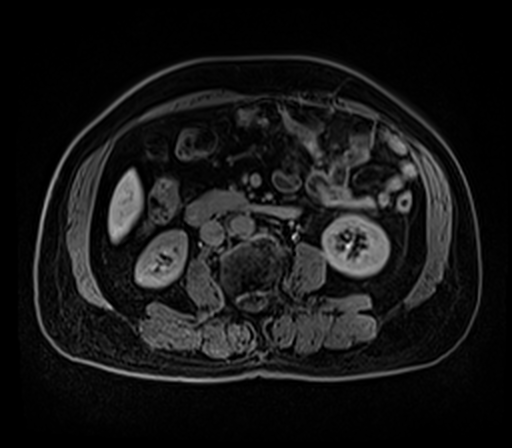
Liver MRI in the hepatobiliary phase after gadoxetic acid, axial slice.
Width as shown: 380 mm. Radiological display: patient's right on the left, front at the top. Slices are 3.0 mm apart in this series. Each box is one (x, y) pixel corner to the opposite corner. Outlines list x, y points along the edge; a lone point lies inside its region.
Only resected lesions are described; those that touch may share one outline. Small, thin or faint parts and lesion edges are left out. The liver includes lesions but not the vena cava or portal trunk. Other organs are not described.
The liver lies at outline 130,170 135,174 139,184 141,205 129,227 114,239 110,235 110,224 108,223 110,202 118,182. The right paraspinal muscle group occupies outline 144,322 175,322 194,328 205,326 208,322 225,322 228,326 237,324 245,328 251,339 247,347 234,349 231,357 206,357 199,349 160,349 150,345 138,329. The left paraspinal muscle group is seen at outline 300,312 313,312 320,316 371,316 375,318 375,337 343,347 332,347 322,341 319,347 307,351 294,351 284,347 281,341 274,341 270,326 280,318 288,316 295,320.
No resected lesion lies on this slice.